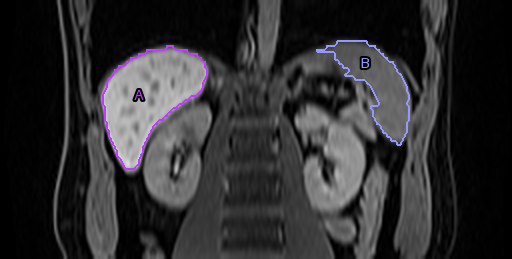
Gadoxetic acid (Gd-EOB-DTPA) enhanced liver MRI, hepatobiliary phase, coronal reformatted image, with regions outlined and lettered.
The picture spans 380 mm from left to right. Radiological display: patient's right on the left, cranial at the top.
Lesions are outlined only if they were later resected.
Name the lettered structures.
A: liver
B: spleen